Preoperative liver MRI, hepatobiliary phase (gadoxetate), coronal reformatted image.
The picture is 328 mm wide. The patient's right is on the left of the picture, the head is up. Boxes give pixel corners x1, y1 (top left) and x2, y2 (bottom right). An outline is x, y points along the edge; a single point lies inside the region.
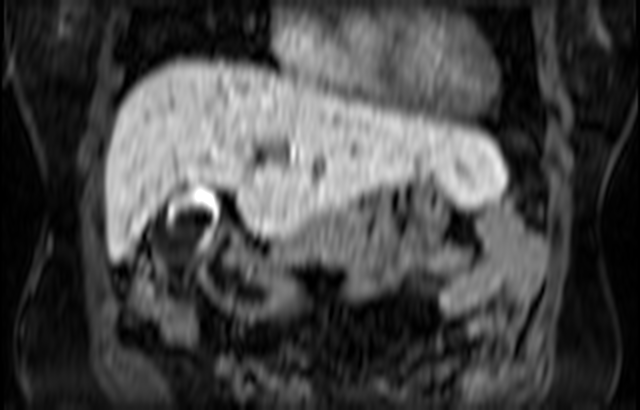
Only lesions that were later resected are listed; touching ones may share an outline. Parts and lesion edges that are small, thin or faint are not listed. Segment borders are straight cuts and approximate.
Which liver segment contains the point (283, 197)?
Segment III.
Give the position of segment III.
Outline 279,157 506,157 515,169 511,189 486,211 459,211 430,177 411,177 363,190 356,204 331,204 290,238 253,238 236,192.
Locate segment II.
Outline 325,95 354,96 357,103 400,103 403,109 450,109 457,123 472,123 475,130 492,130 503,145 505,156 284,156 291,143 300,143 308,135 318,97.
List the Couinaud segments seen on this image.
Segments II, III, IV, V and VIII.
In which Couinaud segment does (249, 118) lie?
Segment IV.